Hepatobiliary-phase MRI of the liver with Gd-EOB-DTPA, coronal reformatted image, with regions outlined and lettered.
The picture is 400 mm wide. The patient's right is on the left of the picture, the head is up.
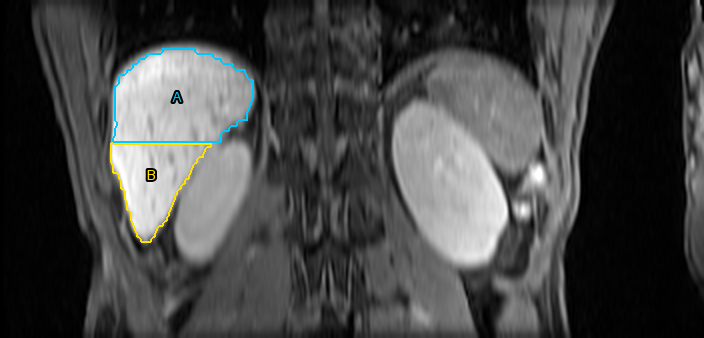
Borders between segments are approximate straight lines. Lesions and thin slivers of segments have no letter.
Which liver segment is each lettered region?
A: segment VII (right posterior section, superior)
B: segment VI (right posterior section, inferior)